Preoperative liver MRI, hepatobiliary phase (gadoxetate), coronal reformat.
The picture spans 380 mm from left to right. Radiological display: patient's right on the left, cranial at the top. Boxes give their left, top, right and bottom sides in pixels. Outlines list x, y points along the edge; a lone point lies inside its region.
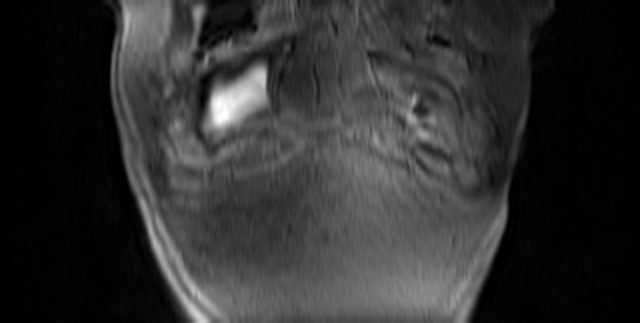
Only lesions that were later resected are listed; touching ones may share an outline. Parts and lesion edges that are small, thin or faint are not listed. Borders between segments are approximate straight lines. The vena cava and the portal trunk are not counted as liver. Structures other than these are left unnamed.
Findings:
- Liver: (227, 100)
No resected lesion lies on this slice.